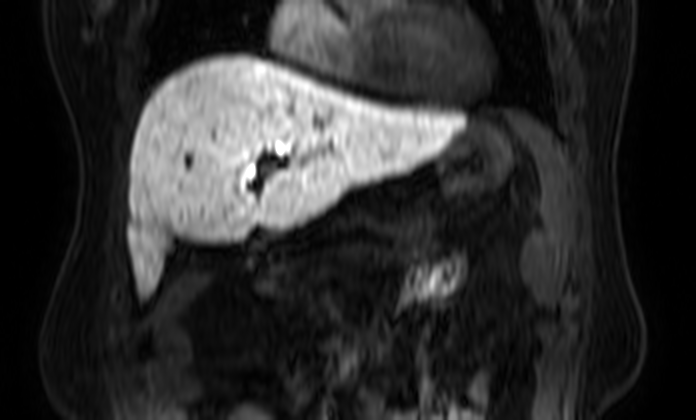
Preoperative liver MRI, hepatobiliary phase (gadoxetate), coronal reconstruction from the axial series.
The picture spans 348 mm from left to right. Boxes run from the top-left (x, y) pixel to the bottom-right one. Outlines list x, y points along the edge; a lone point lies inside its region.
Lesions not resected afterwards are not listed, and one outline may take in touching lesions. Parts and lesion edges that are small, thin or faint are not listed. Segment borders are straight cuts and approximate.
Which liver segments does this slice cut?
S2, S3, S4 and S5.
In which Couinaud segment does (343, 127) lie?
S2.
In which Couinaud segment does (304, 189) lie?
S3.
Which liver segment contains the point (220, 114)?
S4.